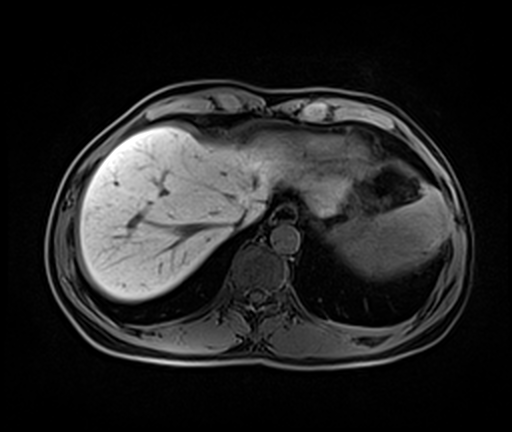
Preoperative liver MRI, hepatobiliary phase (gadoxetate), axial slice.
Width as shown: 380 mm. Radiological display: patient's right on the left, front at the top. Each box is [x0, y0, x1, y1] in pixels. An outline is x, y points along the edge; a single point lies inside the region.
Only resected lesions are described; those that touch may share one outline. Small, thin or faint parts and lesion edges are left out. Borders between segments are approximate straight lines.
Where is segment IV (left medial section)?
Outline 152,124 177,126 196,138 231,146 229,149 237,180 239,209 130,135 134,130.
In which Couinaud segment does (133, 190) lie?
Segment VIII (right anterior section, superior).
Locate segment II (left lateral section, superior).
Outline 258,134 269,134 277,138 283,150 283,173 269,188 269,201 250,201 243,211 240,211 238,180 230,148 235,148 238,144 247,144 and outline 310,176 345,176 351,180 351,187 337,211 329,215 312,213 300,189 302,180.
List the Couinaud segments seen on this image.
Segments I, II, IV, VII and VIII.
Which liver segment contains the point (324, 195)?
Segment II (left lateral section, superior).